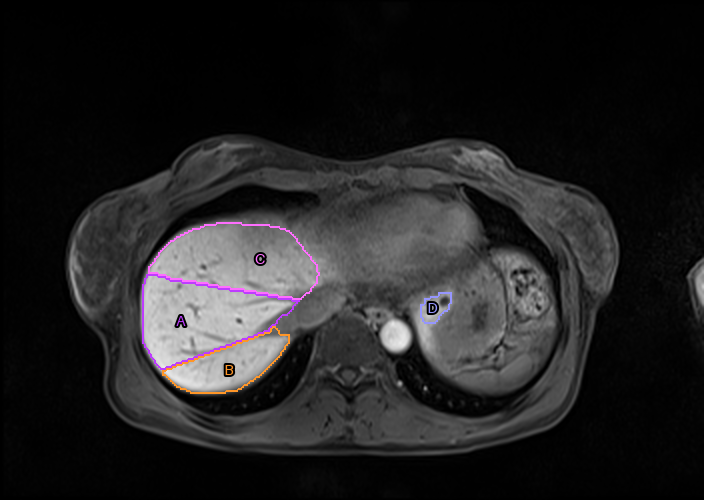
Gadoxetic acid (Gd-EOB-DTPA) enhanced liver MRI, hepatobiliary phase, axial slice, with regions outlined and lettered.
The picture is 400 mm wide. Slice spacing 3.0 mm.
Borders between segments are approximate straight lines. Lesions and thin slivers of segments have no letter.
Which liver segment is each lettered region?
A: segment VIII
B: segment VII
C: segment IV
D: segment II